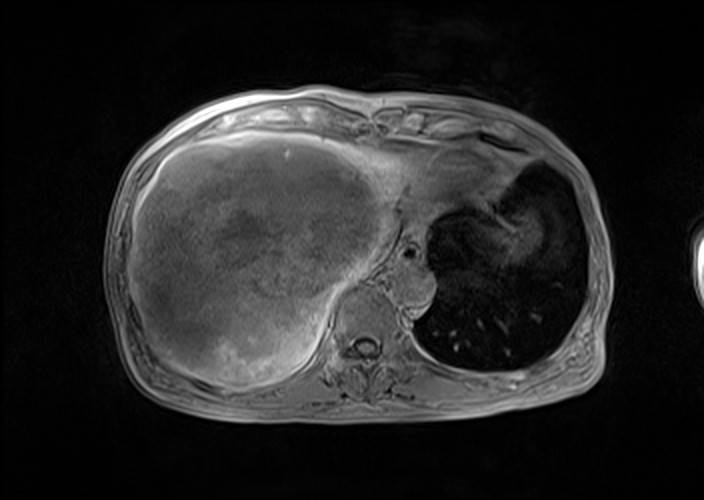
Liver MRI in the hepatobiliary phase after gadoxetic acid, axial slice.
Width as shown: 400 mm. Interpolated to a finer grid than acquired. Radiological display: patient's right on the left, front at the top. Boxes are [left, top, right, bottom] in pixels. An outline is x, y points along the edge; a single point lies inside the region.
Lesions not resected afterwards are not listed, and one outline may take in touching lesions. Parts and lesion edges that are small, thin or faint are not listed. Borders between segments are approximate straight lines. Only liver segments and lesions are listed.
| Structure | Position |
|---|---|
| segment 2 | (399, 174) |
| segment 4 | (352, 181) |
| segment 7 | (245, 340) |
| segment 8 | (224, 215) |
| lesion | [134, 132, 381, 381]; lying in segment 8 with extension into segments 7 and 4; measuring 151 mm on this slice; hypointense to the surrounding liver |